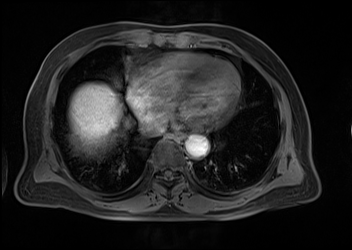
Gd-EOB-DTPA MRI, hepatobiliary phase, before liver resection: 8 axial images, cranial to caudal.
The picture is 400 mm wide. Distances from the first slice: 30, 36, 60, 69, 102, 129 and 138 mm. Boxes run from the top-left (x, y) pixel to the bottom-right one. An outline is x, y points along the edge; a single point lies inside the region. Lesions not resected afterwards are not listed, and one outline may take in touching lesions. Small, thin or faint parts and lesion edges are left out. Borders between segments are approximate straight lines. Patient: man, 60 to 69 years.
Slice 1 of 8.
Seen here: segments IV, VII and VIII.
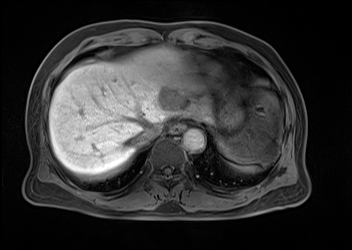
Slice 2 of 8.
Seen here: segments II, IV, VII and VIII. Hepatic lesion at (158, 86) to (190, 110), lying in segment II, measuring 39 mm on this slice, hypointense relative to the liver.
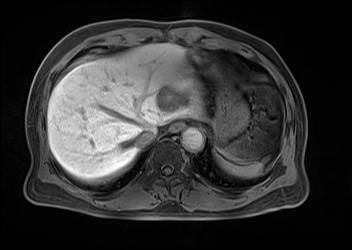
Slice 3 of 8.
Seen here: segments II, IV, VII and VIII. Hepatic lesion at (156, 85) to (189, 111), located in segment II, 40 mm across on this slice, hypointense relative to the liver.
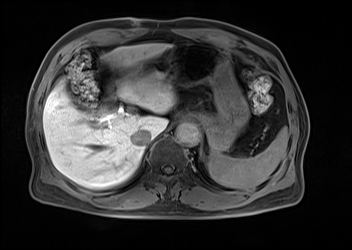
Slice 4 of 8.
Seen here: segments I, III, V and VI.
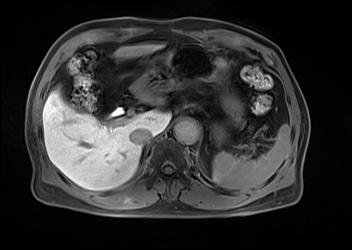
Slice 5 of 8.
Seen here: segments I, III, V and VI.
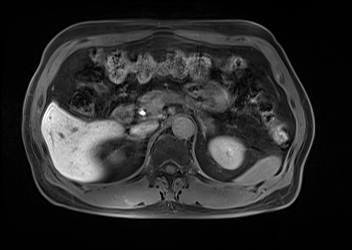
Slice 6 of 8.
Seen here: segments V and VI.
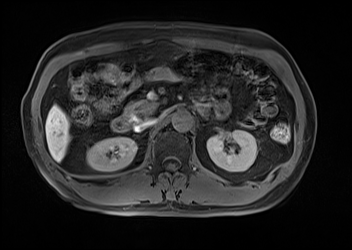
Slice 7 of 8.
Seen here: the liver.
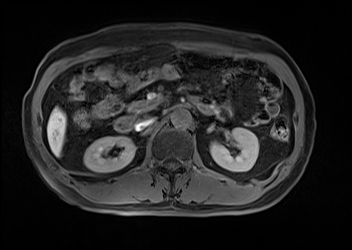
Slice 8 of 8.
Seen here: the liver.
Summary: hepatic lesion in segment II, up to 40 mm across; later resected. Pathology result on record: intrahepatic cholangiocarcinoma. Pathology of the surrounding liver: fibrosis or cirrhosis.